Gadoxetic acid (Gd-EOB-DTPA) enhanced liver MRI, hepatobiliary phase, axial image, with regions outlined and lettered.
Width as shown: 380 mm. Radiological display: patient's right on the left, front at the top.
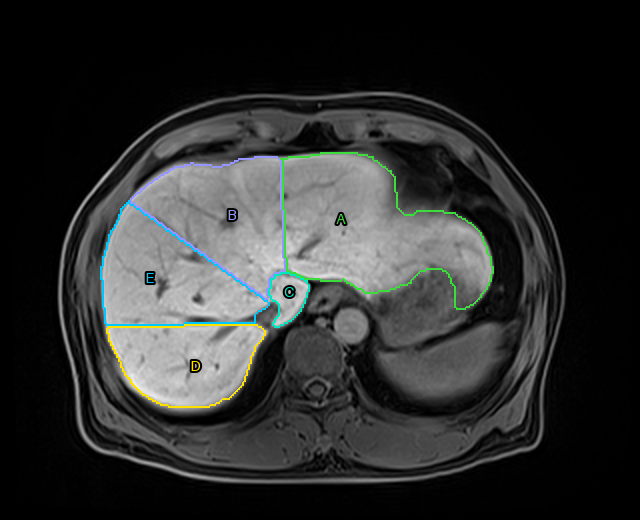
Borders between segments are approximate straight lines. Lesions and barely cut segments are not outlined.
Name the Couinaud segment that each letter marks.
A: segment II (left lateral section, superior)
B: segment IV (left medial section)
C: segment I (caudate lobe)
D: segment VII (right posterior section, superior)
E: segment VIII (right anterior section, superior)